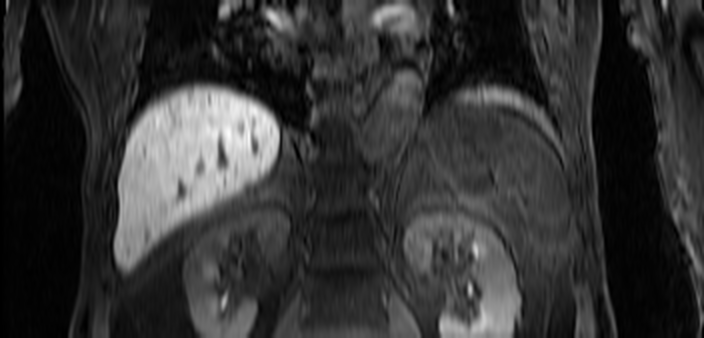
Hepatobiliary-phase MRI of the liver with Gd-EOB-DTPA, coronal reconstruction from the axial series.
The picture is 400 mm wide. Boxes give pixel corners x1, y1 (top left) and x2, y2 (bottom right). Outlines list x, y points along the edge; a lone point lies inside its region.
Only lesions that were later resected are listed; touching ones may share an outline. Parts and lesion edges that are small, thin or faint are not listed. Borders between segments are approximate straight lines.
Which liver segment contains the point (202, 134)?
Couinaud segment VII.
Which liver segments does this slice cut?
Couinaud segments II, VI and VII.
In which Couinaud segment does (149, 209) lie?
Couinaud segment VI.